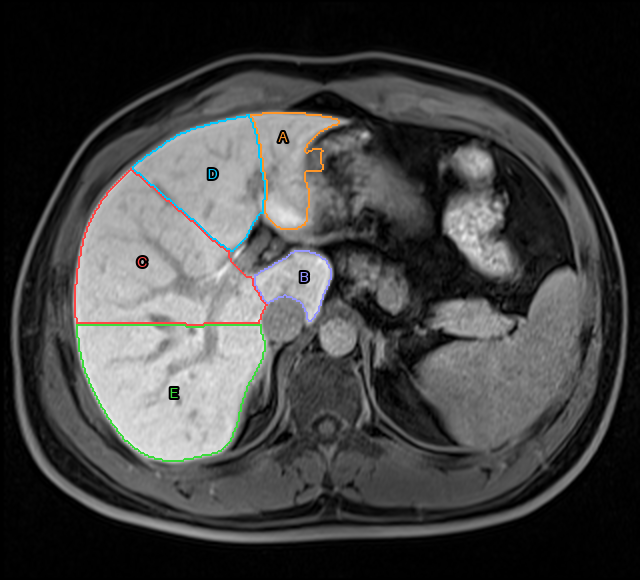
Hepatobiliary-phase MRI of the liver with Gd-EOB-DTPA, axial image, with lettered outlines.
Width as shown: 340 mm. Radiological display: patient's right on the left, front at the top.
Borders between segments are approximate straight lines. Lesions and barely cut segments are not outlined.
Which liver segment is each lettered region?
A: segment III (left lateral section, inferior)
B: segment I (caudate lobe)
C: segment VIII (right anterior section, superior)
D: segment IV (left medial section)
E: segment VII (right posterior section, superior)